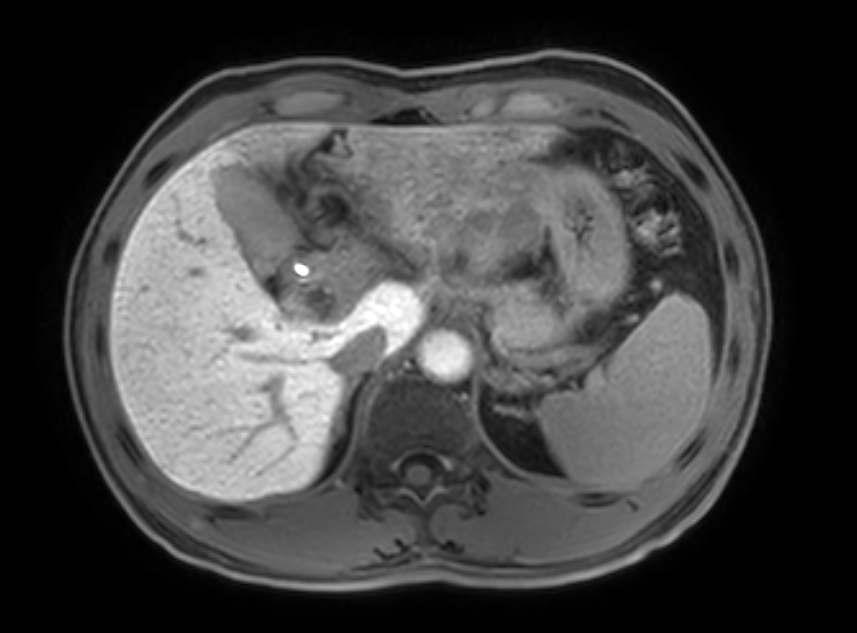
Gd-EOB-DTPA MRI, hepatobiliary phase, before liver resection, transverse slice.
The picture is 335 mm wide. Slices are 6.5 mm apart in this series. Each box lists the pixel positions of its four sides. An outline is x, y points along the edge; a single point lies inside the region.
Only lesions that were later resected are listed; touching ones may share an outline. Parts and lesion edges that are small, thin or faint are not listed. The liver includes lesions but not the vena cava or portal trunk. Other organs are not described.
On this slice:
- Liver: outline (282, 124) (329, 131) (302, 163) (228, 166) (214, 178) (222, 226) (277, 317) (313, 332) (337, 329) (371, 289) (402, 284) (420, 300) (423, 318) (394, 351) (378, 331) (364, 331) (343, 340) (328, 359) (342, 394) (309, 481) (224, 501) (169, 480) (129, 426) (109, 356) (114, 278) (144, 210) (168, 182) (214, 144) and outline (354, 125) (556, 131) (561, 138) (552, 152) (531, 160) (547, 165) (555, 178) (553, 211) (535, 254) (500, 281) (470, 289) (424, 273) (397, 251) (374, 210) (343, 180) (353, 159) (348, 136)
- Spleen: outline (671, 296) (701, 308) (708, 335) (704, 396) (685, 439) (666, 462) (623, 485) (601, 485) (570, 473) (558, 458) (555, 443) (547, 439) (547, 412) (562, 397) (600, 389) (623, 342)
- Liver lesion: outline (509, 165) (532, 168) (547, 187) (545, 232) (527, 261) (493, 284) (462, 286) (430, 277) (397, 251) (383, 218) (400, 198) (438, 175); measuring 66 mm on this slice